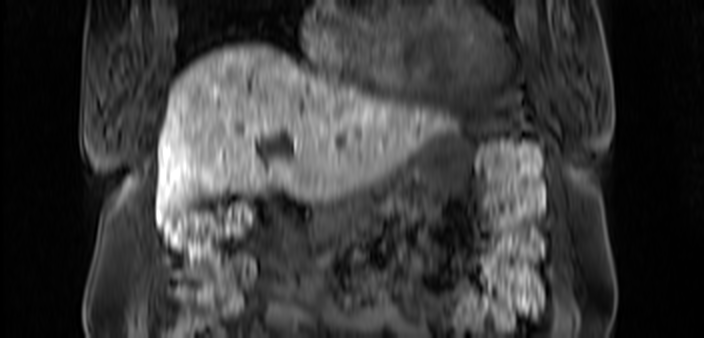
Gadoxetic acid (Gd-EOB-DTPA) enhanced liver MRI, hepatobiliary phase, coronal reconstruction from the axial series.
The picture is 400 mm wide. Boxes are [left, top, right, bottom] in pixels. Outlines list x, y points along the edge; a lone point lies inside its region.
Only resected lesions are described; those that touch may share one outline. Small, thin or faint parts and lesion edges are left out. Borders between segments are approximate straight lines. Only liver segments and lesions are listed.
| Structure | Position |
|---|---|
| segment II | outline 323,79 340,79 343,85 361,85 375,95 396,95 399,100 430,100 455,117 459,135 441,131 426,147 412,153 292,152 313,127 322,127 328,120 322,109 328,98 |
| segment III | [266, 153, 411, 200] |
| segment IV | outline 248,38 270,42 323,75 327,98 321,109 327,120 313,126 287,157 267,159 271,189 225,194 222,200 187,200 188,186 196,180 156,151 172,85 199,53 |
| segment V | outline 169,163 178,164 179,172 184,174 187,180 195,180 194,184 187,186 185,196 191,204 186,210 171,210 168,216 163,217 163,225 157,226 158,164 |
No lesion that was later resected is cut by this slice.